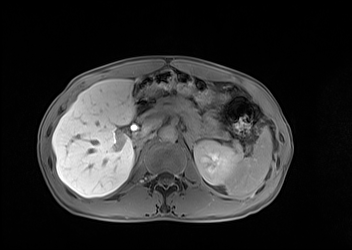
Preoperative liver MRI, hepatobiliary phase (gadoxetate), transverse slice.
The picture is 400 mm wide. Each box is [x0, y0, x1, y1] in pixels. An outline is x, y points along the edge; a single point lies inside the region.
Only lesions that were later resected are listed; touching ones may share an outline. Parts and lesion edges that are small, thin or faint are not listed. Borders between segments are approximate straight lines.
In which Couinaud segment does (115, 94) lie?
Segment IV.
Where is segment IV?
Outline 111,79 129,80 132,83 130,97 134,111 131,119 127,123 124,124 120,121 89,90 89,88 94,84.
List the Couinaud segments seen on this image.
Segments IV, V and VI.
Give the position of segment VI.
[54, 144, 133, 197].